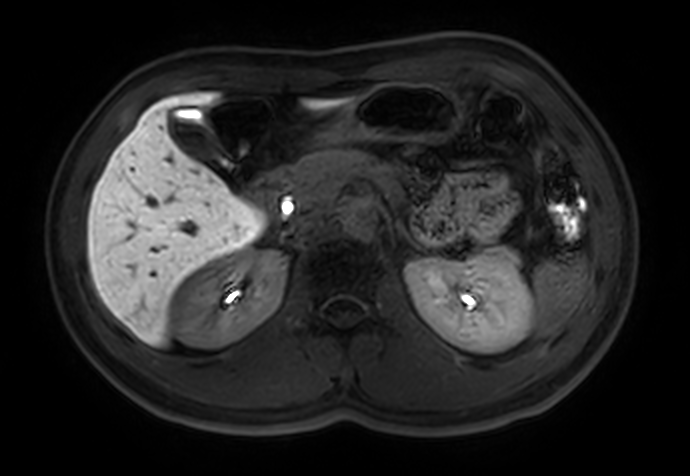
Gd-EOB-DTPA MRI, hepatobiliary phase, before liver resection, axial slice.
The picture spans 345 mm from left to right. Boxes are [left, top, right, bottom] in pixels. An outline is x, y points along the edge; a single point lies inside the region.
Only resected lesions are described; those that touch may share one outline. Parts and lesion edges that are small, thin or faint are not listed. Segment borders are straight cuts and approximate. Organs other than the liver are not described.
Couinaud segment V is seen at outline 164,100 173,100 165,120 171,141 190,160 217,176 232,196 259,214 261,225 257,233 88,231 94,188 112,154 140,118. Couinaud segment VI lies at outline 88,232 255,235 239,247 210,257 179,280 167,302 165,339 154,345 138,337 102,299 90,269.